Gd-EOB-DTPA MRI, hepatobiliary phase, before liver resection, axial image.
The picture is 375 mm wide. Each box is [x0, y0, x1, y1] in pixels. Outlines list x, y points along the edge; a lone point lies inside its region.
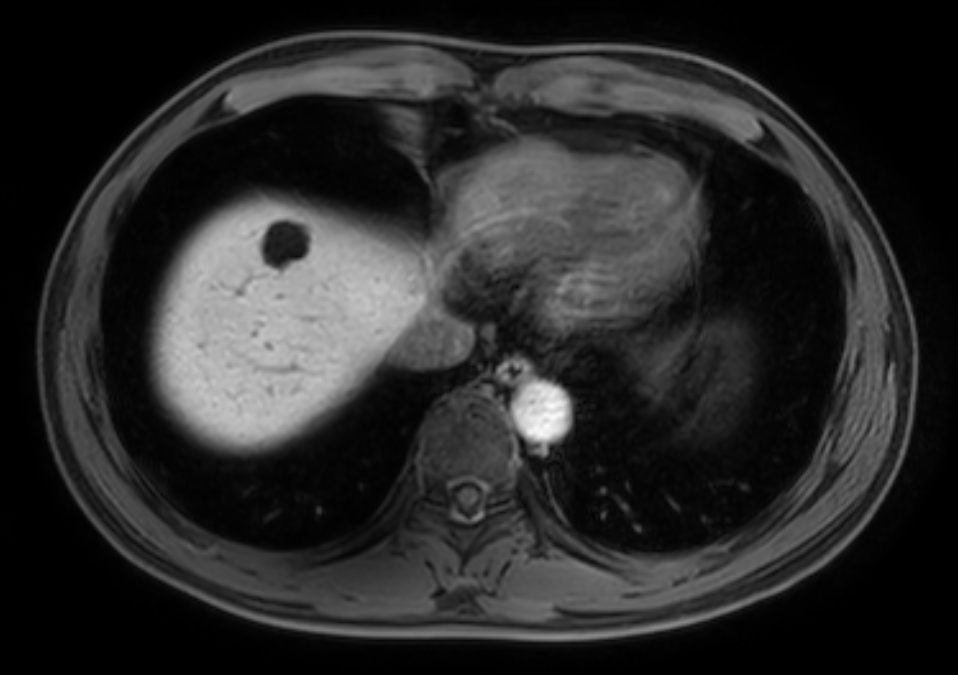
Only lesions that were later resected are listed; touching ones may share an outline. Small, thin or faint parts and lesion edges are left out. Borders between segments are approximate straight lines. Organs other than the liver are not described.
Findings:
- Segment II (left lateral section, superior): outline 389,245 409,260 417,279 420,303 410,319
- Segment IV (left medial section): outline 261,200 332,218 388,244 409,318 406,324 399,331 393,329 227,213
- Segment VII (right posterior section, superior): outline 353,377 358,377 350,388 298,430 254,446 226,445 203,436 166,395
- Segment VIII (right anterior section, superior): outline 225,213 398,332 380,356 358,376 166,394 157,363 166,294 191,242
No resected lesion lies on this slice.